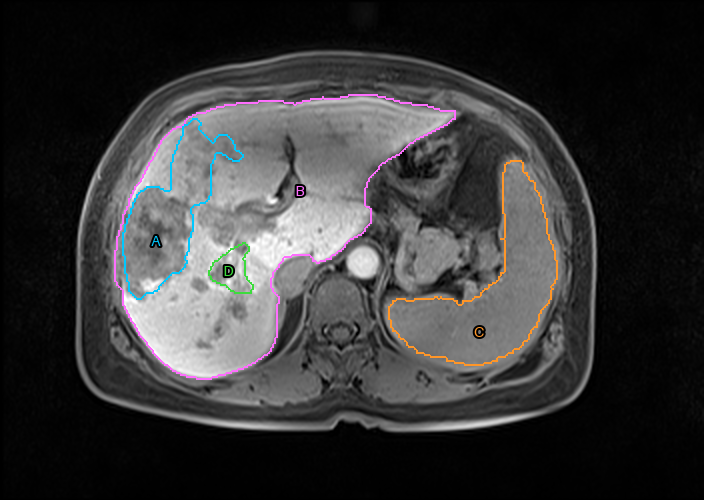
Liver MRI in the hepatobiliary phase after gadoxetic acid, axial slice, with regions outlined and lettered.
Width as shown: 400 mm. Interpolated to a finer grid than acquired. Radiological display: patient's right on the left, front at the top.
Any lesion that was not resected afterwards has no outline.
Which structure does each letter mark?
A: focal liver lesion (later resected)
B: liver
C: spleen
D: focal liver lesion (later resected)